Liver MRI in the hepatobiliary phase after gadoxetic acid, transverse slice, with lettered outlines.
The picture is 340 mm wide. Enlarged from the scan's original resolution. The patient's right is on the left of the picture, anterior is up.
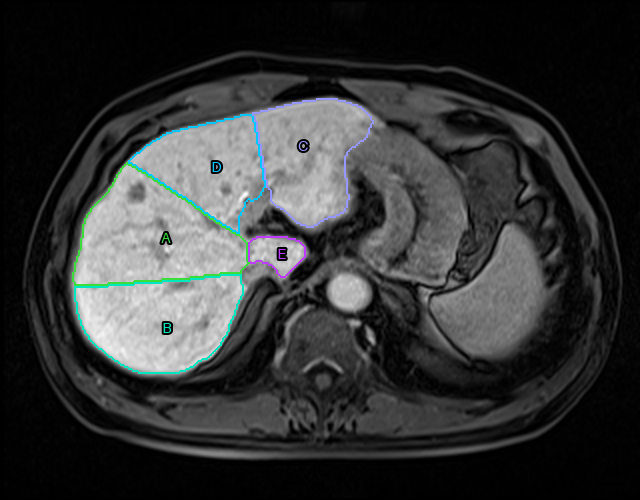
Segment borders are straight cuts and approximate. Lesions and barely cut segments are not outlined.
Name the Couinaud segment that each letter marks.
A: segment VIII
B: segment VII
C: segment II
D: segment IV
E: segment I